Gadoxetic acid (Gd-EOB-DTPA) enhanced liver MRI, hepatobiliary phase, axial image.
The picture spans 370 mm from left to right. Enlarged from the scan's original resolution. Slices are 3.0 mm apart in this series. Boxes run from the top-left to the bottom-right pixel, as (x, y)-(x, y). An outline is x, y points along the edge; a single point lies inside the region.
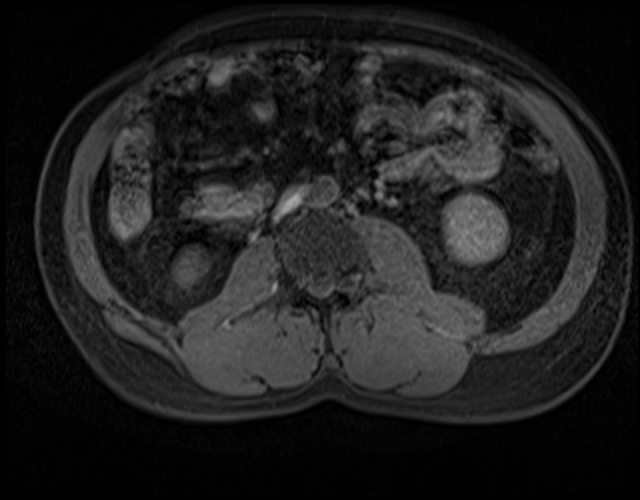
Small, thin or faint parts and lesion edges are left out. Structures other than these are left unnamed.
Right paraspinal muscle group (erector spinae): outline (260, 308) (276, 314) (289, 308) (292, 318) (311, 320) (317, 365) (309, 379) (295, 387) (266, 383) (263, 393) (253, 395) (224, 395) (200, 385) (184, 363) (186, 336) (218, 320) (233, 326). The left paraspinal muscle group (erector spinae) is seen at outline (376, 294) (401, 298) (415, 310) (428, 336) (455, 342) (469, 354) (455, 381) (427, 393) (400, 393) (397, 387) (370, 389) (348, 377) (344, 356) (332, 349) (332, 320) (357, 310).